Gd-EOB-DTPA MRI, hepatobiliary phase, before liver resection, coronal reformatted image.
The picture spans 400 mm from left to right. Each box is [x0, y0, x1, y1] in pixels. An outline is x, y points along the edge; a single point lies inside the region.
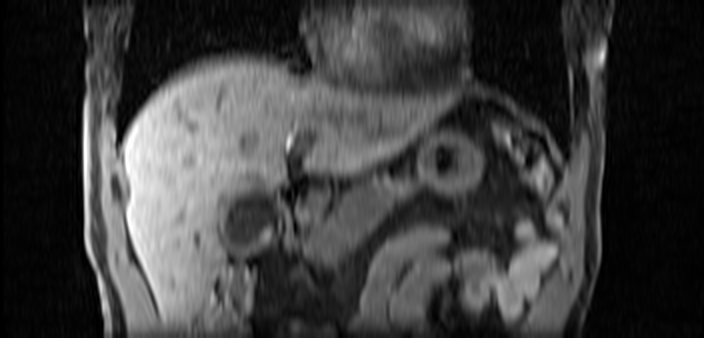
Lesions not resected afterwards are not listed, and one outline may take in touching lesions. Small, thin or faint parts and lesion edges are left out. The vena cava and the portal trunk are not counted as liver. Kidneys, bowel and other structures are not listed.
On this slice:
- Liver: outline 209,53 296,58 279,67 295,79 326,79 335,90 453,98 410,142 354,173 307,168 304,159 316,138 295,136 283,154 285,172 278,184 270,189 251,184 223,207 217,228 223,267 183,337 166,337 130,236 126,138 162,85